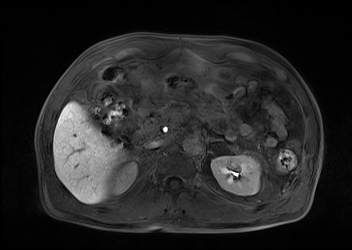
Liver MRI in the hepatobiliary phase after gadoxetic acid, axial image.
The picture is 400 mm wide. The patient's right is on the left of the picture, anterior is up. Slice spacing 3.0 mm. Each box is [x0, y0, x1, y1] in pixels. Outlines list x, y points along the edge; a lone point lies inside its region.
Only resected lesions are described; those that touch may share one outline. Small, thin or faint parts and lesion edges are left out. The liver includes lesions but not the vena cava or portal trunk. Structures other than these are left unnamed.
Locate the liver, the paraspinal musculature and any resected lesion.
Liver: outline 70,103 74,103 79,106 90,126 106,139 116,154 115,161 105,181 104,195 96,202 88,203 77,198 59,178 55,169 53,148 54,133 63,109. Right paraspinal musculature: outline 146,194 149,194 155,201 158,200 162,195 166,194 169,197 170,204 163,210 160,215 142,220 111,221 103,217 104,213 116,208 121,204 139,197 141,198. Left paraspinal musculature: outline 183,193 189,196 191,201 199,193 215,202 217,200 224,200 246,212 249,215 249,218 233,221 219,221 201,220 189,217 185,214 185,211 178,205 178,199.
This slice passes through no resected lesion.